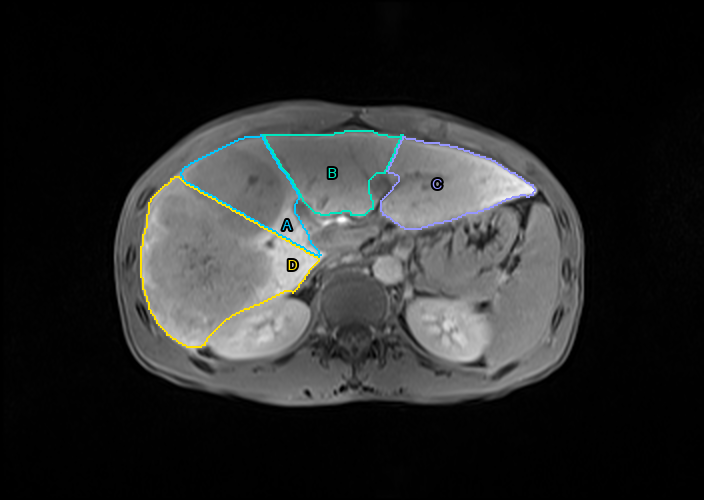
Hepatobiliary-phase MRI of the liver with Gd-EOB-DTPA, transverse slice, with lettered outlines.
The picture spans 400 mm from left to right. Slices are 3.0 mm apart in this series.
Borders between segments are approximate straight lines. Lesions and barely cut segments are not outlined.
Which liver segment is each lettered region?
A: segment V (right anterior section, inferior)
B: segment IV (left medial section)
C: segment III (left lateral section, inferior)
D: segment VI (right posterior section, inferior)